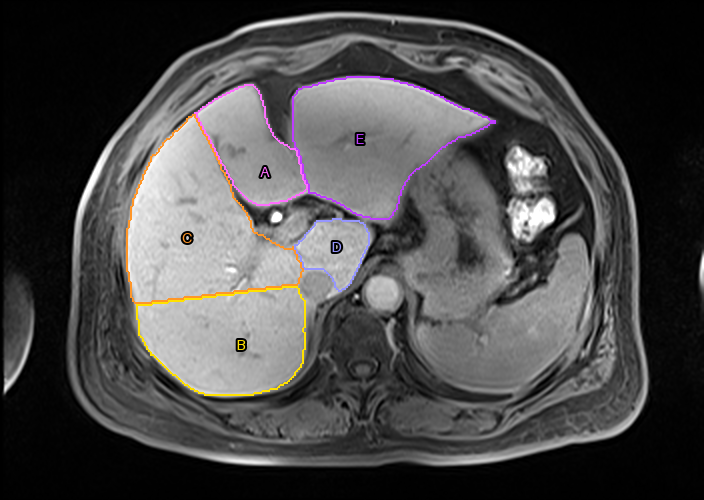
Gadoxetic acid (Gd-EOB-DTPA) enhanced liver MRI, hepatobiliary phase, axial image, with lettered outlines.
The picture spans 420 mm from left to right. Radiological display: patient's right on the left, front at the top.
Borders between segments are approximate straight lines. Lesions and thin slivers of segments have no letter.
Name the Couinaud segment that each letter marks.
A: segment 4
B: segment 6
C: segment 5
D: segment 1
E: segment 3